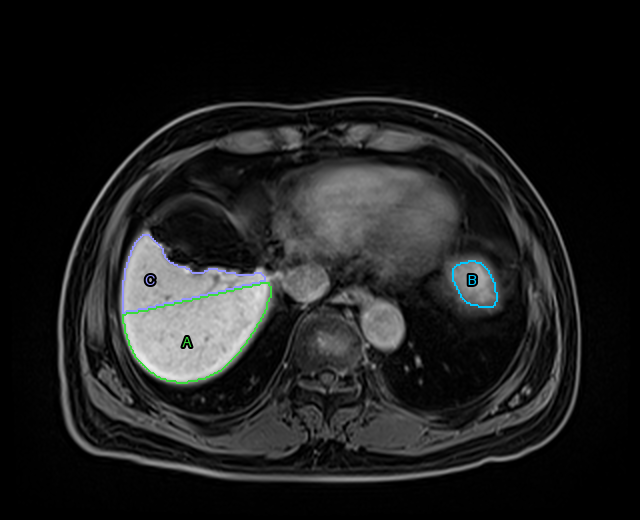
Preoperative liver MRI, hepatobiliary phase (gadoxetate), transverse slice, with lettered outlines.
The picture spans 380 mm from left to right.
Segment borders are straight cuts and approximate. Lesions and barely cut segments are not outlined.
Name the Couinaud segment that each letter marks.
A: segment VII
B: segment II
C: segment VIII